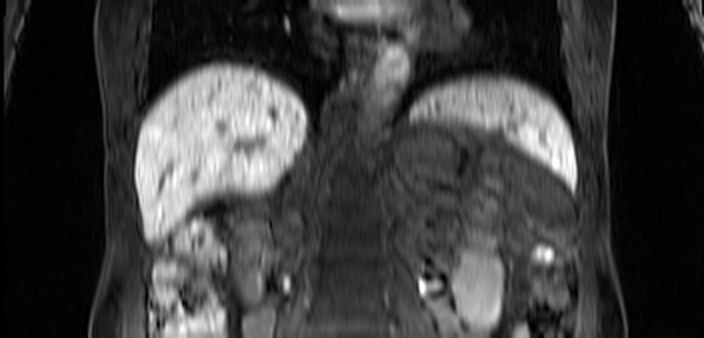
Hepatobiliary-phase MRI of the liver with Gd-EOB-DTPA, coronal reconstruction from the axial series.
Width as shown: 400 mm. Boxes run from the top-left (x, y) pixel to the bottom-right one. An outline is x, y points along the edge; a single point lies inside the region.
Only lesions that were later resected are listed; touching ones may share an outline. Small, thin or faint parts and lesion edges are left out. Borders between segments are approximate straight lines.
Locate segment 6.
(136, 121) to (305, 242).
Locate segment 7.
(146, 63) to (305, 120).
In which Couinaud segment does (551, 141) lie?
Segment 3.
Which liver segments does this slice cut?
Segments 2, 3, 6 and 7.